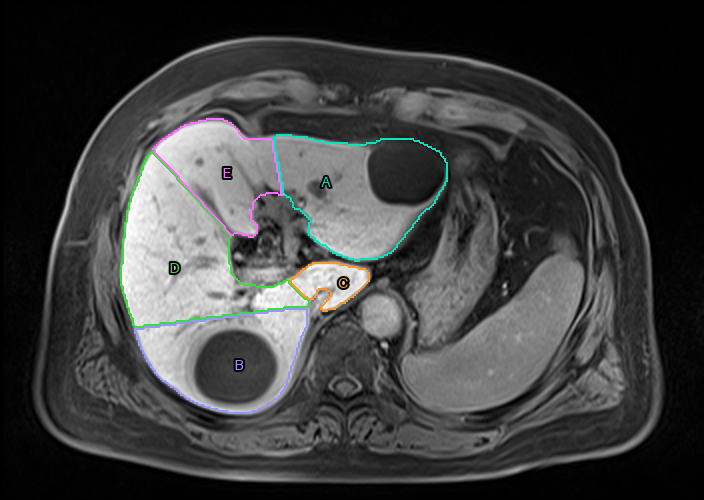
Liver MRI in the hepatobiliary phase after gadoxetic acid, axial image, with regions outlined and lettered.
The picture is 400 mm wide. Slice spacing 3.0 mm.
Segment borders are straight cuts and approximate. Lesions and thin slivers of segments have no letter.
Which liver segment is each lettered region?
A: Couinaud segment II
B: Couinaud segment VII
C: Couinaud segment I
D: Couinaud segment VIII
E: Couinaud segment IV